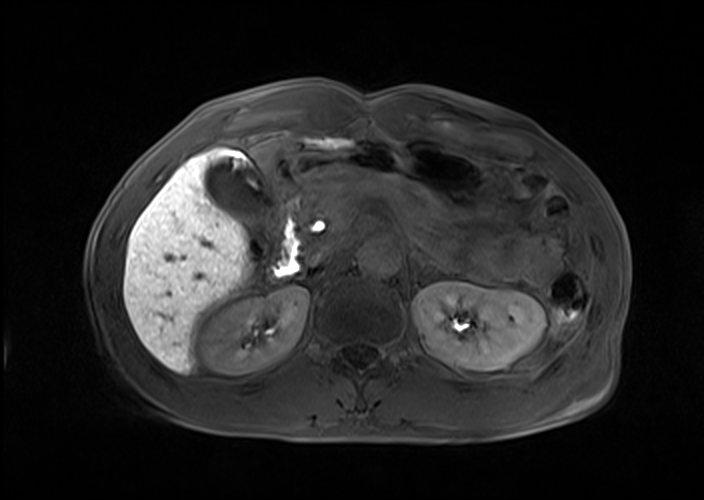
Hepatobiliary-phase MRI of the liver with Gd-EOB-DTPA, axial slice.
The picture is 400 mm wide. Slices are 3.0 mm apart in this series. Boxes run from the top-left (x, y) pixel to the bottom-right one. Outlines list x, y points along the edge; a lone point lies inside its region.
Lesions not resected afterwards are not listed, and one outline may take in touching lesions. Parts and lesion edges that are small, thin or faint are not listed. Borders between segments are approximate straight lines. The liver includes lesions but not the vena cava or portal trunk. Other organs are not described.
The liver occupies (124, 146) to (249, 375) and (302, 136) to (355, 149). The right paraspinal muscle group (erector spinae) lies at (286, 404). The left paraspinal muscle group (erector spinae) is seen at (422, 404).